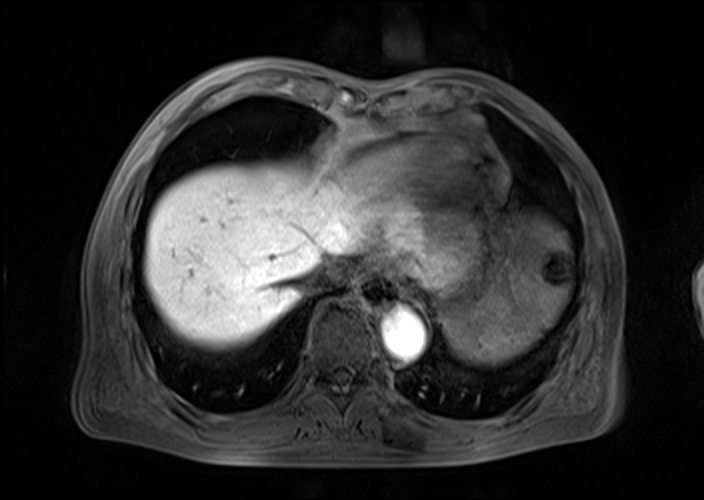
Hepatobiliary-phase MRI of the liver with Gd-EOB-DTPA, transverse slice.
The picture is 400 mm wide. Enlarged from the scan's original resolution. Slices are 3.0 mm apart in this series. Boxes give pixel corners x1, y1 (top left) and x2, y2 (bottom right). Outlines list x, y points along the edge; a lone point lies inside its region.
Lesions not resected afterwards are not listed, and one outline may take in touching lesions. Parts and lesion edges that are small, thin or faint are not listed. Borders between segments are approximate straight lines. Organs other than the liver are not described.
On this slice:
- Segment II: outline 330,186 337,186 347,196 355,213 361,216 361,241 353,253 328,253 328,234 332,225 and point (403, 226) and point (440, 268)
- Segment IV: outline 254,162 289,162 303,166 304,170 331,184 331,225 321,263 304,263 194,173 228,164
- Segment VII: outline 148,288 293,288 299,299 281,319 255,339 237,347 214,347 192,343 176,333 154,303
- Segment VIII: outline 192,172 210,190 233,204 240,214 253,220 268,236 307,264 309,273 290,279 291,287 148,287 144,262 146,228 152,206 164,190
No lesion that was later resected is cut by this slice.